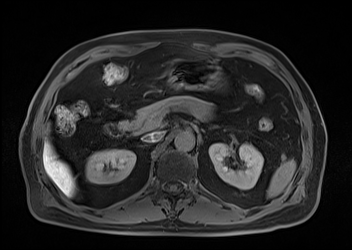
Preoperative liver MRI, hepatobiliary phase (gadoxetate), axial image.
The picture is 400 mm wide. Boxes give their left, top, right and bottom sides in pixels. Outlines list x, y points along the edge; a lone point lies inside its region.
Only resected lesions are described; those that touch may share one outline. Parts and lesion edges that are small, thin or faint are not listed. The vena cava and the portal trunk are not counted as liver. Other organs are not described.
{"liver": "outline (46, 141) (51, 145) (55, 157) (67, 164) (72, 177) (75, 180) (76, 186) (74, 189) (74, 194) (71, 197) (65, 196) (64, 193) (57, 187) (45, 172) (43, 165) (43, 150)", "spleen": "left=268, top=162, right=292, bottom=194", "right paraspinal muscle group (erector spinae)": "left=104, top=198, right=169, bottom=222", "left paraspinal muscle group (erector spinae)": "left=176, top=196, right=243, bottom=223"}
No lesion that was later resected is cut by this slice.